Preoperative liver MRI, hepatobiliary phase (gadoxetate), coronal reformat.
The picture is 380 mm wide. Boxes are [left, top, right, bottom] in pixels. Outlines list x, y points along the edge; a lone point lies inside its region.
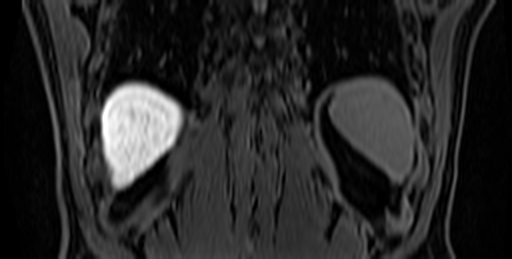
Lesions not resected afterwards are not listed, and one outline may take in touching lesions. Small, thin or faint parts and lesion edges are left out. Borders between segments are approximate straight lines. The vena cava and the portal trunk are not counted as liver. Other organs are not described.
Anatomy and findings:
- Liver: outline 123,85 146,85 172,101 179,110 179,128 169,148 160,153 142,173 126,185 115,185 104,152 102,114 112,94
- Spleen: outline 351,81 384,81 393,90 407,118 411,130 407,154 411,160 407,164 411,168 400,181 393,181 376,161 361,149 357,149 340,126 332,120 330,106 340,90 346,89
No resected lesion lies on this slice.